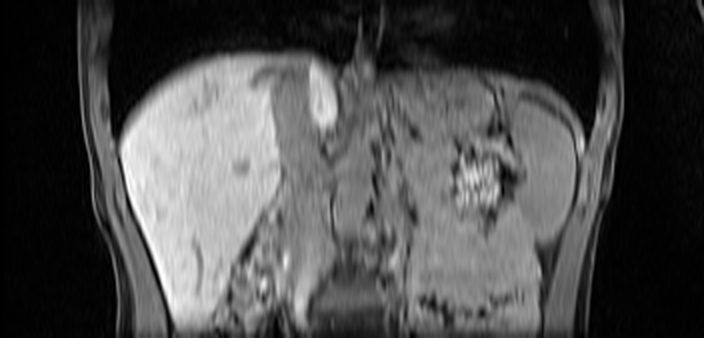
Gd-EOB-DTPA MRI, hepatobiliary phase, before liver resection, coronal reconstruction from the axial series.
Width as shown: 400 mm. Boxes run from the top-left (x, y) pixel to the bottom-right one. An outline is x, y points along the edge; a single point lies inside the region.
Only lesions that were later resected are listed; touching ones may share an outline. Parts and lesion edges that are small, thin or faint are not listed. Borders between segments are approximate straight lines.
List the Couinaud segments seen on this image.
Couinaud segments I, V and VIII.
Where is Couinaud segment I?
(308, 63) to (337, 131).
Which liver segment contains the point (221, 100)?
Couinaud segment VIII.
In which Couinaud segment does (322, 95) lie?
Couinaud segment I.
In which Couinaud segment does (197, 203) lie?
Couinaud segment V.